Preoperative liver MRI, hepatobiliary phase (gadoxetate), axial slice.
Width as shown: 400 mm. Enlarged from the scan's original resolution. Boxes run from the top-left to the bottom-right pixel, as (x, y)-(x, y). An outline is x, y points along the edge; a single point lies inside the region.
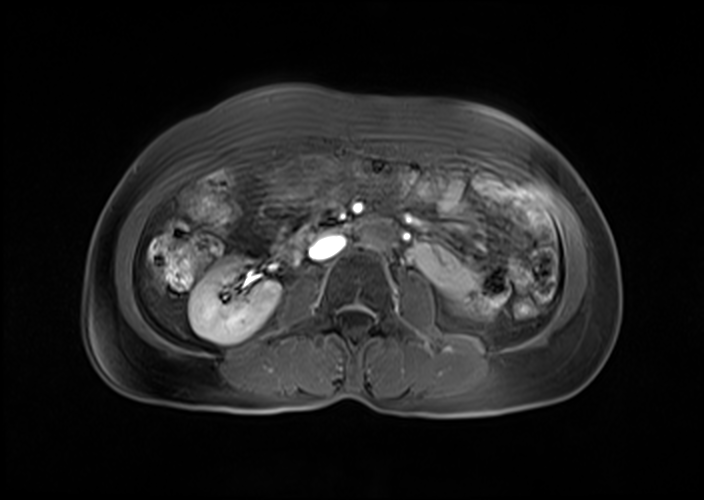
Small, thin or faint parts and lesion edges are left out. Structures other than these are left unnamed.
The right paraspinal muscle group occupies (220, 338)-(339, 391). Left paraspinal muscle group: (416, 370).